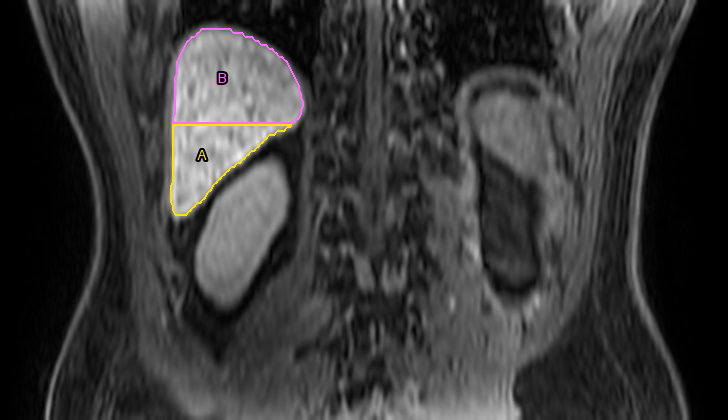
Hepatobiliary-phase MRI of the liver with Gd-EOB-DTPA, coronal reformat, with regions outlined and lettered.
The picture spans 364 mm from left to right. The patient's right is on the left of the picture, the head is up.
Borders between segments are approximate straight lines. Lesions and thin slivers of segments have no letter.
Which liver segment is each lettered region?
A: segment 6
B: segment 7